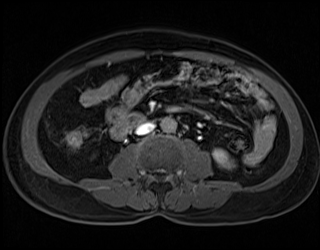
Preoperative liver MRI, hepatobiliary phase (gadoxetate), axial image.
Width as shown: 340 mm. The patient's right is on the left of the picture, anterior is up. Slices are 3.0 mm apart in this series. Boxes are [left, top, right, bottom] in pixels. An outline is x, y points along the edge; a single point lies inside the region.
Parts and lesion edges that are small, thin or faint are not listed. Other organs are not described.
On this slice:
- Right paraspinal muscle group (erector spinae): outline 122,184 139,185 144,192 146,190 150,191 156,200 156,204 153,206 150,202 147,208 138,210 127,203 121,206 108,204 94,194 94,192 98,189 109,189
- Left paraspinal muscle group (erector spinae): outline 187,183 196,184 223,193 228,191 229,195 218,206 214,204 208,207 198,208 189,205 181,211 170,209 169,206 165,203 166,194